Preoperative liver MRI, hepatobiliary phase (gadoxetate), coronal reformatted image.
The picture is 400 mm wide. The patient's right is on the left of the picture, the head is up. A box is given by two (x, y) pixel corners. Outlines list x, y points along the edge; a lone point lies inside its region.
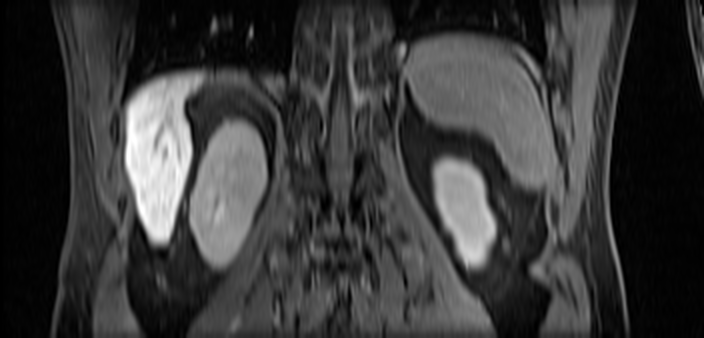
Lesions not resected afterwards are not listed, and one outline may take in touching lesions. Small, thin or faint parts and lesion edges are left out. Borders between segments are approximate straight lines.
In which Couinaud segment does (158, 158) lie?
Segment 6.
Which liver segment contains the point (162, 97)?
Segment 7.
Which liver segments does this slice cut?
Segments 6 and 7.